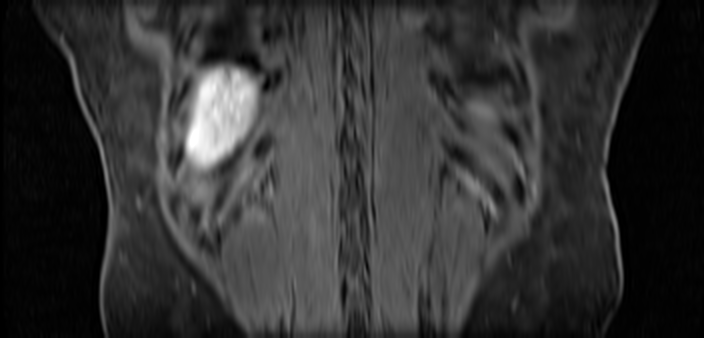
Preoperative liver MRI, hepatobiliary phase (gadoxetate), coronal reformat.
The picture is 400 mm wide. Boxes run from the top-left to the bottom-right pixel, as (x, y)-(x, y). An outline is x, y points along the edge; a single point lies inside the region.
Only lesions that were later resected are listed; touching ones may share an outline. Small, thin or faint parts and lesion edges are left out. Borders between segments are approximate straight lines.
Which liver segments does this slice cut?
Segments VI and VII.
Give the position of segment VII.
Outline (215, 69) (240, 69) (243, 79) (250, 79) (257, 85) (257, 104) (252, 116) (192, 115) (192, 101) (198, 85).
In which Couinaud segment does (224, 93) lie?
Segment VII.